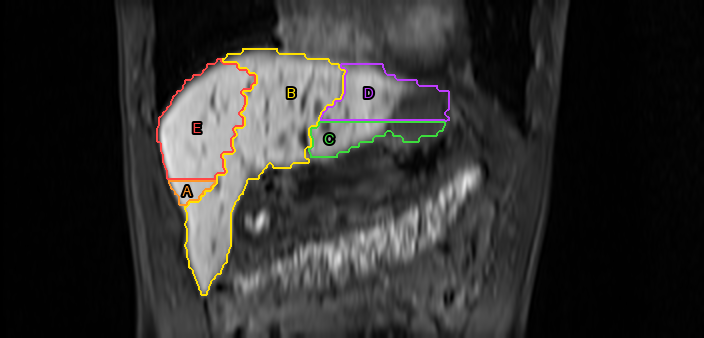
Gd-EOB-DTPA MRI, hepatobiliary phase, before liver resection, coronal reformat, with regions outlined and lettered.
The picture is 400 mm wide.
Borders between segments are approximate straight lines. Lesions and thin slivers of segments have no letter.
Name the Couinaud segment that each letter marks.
A: S5
B: S4
C: S3
D: S2
E: S8